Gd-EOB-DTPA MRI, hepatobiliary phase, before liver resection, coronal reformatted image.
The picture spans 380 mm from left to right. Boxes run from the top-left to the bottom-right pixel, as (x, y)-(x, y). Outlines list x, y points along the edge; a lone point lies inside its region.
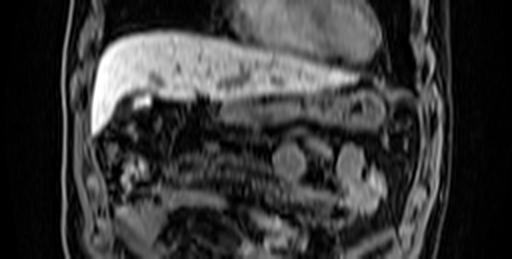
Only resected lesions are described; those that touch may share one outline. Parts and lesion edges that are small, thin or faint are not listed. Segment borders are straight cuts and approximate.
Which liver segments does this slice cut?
Segments II, III, IV and V.
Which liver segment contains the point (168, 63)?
Segment IV.
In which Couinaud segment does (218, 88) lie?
Segment III.
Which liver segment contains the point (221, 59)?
Segment II.